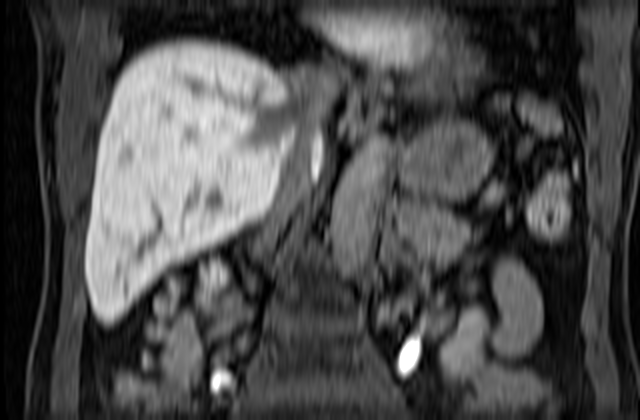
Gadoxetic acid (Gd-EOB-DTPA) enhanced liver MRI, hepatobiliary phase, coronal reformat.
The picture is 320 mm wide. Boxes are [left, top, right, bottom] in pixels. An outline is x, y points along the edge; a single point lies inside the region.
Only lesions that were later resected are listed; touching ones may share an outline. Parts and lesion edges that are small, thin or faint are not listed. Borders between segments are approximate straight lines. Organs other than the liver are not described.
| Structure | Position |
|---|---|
| segment 1 | outline 313,140 321,141 325,155 325,166 319,169 318,181 315,181 314,176 310,173 310,148 |
| segment 5 | outline 267,146 287,147 277,174 249,174 246,147 |
| segment 6 | outline 98,146 245,147 247,173 277,175 279,187 271,208 251,216 226,244 213,244 196,258 177,258 166,272 157,274 116,328 99,328 84,257 |
| segment 7 | outline 100,125 279,126 279,132 249,134 251,140 266,140 266,146 99,146 96,134 |
| segment 8 | outline 163,42 226,42 233,56 248,56 280,77 282,90 235,90 233,96 284,98 297,127 291,145 250,138 288,133 288,125 101,125 106,99 135,56 180,54 |
| liver lesion | outline 257,77 265,78 263,89 267,92 267,96 261,99 260,104 255,104 253,106 253,110 251,111 250,110 250,99 252,96 252,85 256,82; located in segment 8, partly also segment 7; longest diameter 18 mm here; hypointense relative to the liver |